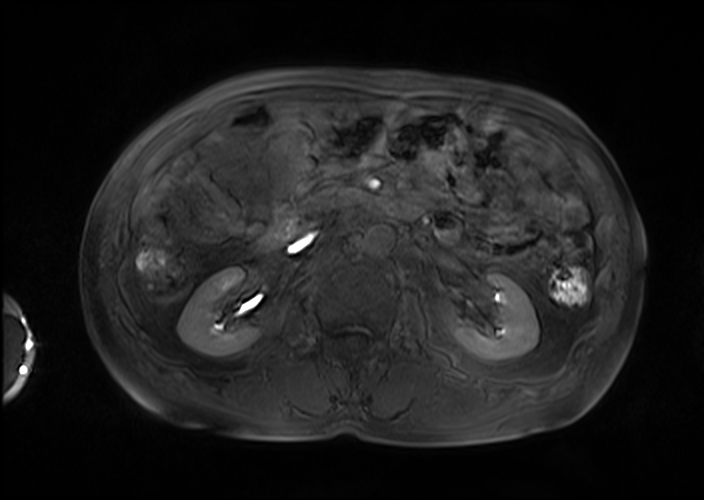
Gadoxetic acid (Gd-EOB-DTPA) enhanced liver MRI, hepatobiliary phase, axial slice.
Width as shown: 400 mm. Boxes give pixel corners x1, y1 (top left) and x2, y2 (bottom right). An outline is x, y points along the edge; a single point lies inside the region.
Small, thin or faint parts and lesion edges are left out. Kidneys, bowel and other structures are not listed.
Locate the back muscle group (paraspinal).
Right back muscle group (paraspinal): (287, 385). The left back muscle group (paraspinal) occupies outline 368,362 381,368 386,376 400,362 433,366 444,376 453,376 483,388 491,407 471,417 427,421 414,419 407,407 387,417 378,415 374,411 374,396 362,387 362,372.